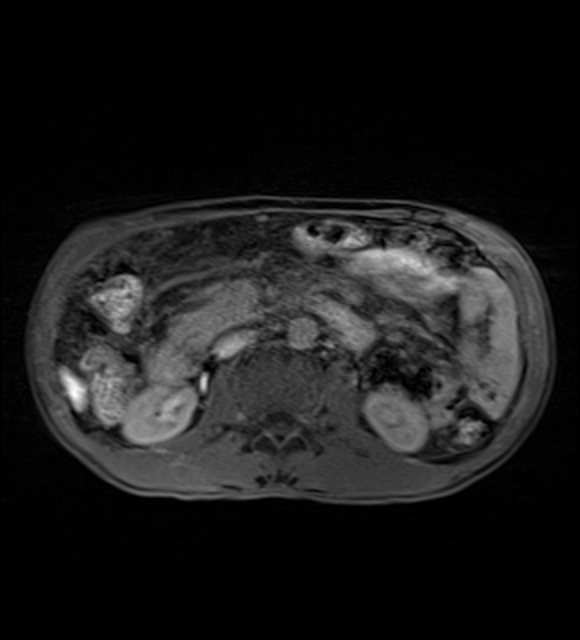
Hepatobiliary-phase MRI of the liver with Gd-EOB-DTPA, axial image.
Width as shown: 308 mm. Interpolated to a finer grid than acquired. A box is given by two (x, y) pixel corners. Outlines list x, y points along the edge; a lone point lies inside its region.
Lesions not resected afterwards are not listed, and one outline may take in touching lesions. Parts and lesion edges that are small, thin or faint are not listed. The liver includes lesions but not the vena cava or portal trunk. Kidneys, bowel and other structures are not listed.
Right paraspinal muscle group (erector spinae): (219, 464). The left paraspinal muscle group (erector spinae) lies at (337, 470).
This slice passes through no resected lesion.